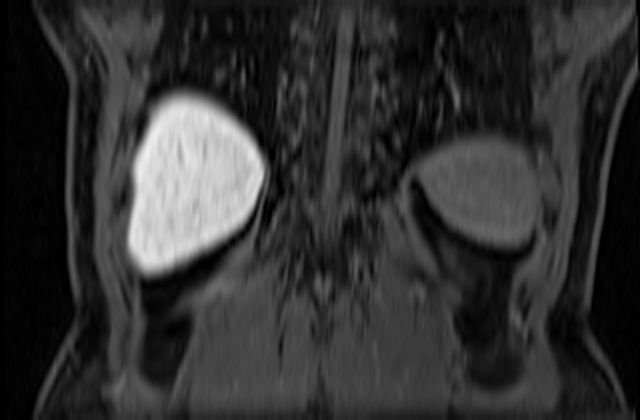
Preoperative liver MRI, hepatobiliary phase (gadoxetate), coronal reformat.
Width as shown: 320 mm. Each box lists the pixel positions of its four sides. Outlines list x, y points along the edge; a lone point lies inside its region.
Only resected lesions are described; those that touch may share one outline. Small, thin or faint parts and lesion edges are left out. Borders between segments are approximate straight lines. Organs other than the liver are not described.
{"Couinaud segment VI": "outline (142, 146) (255, 146) (261, 148) (265, 162) (257, 208) (249, 211) (241, 229) (223, 237) (220, 244) (205, 244) (202, 251) (191, 253) (188, 265) (157, 272) (154, 279) (148, 272) (134, 271) (126, 243) (134, 155)", "Couinaud segment VII": "outline (173, 98) (206, 98) (209, 105) (218, 105) (221, 112) (229, 113) (233, 126) (246, 126) (255, 145) (143, 146) (140, 134) (148, 120) (163, 105) (170, 105)"}